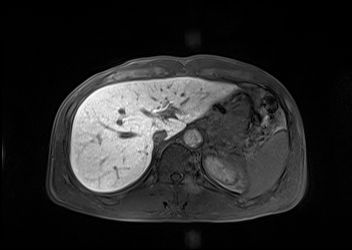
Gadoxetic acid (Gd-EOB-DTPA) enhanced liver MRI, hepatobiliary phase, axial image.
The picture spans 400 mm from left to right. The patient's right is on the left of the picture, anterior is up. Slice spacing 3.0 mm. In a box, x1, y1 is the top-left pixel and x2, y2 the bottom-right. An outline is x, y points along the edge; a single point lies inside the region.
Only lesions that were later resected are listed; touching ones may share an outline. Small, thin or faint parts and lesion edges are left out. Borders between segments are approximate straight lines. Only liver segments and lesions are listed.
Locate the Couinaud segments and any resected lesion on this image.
Segment I (caudate lobe) occupies x1=156 y1=118 x2=186 y2=140. Segment II (left lateral section, superior): x1=168 y1=77 x2=237 y2=123. Segment IV (left medial section) is seen at outline 166,78 168,81 170,117 162,118 157,122 113,83. Segment VII (right posterior section, superior) is seen at x1=70 y1=132 x2=152 y2=192. Segment VIII (right anterior section, superior): outline 110,83 118,88 156,122 156,131 151,139 71,131 74,115 78,106 86,96 95,89.
No resected lesion lies on this slice.